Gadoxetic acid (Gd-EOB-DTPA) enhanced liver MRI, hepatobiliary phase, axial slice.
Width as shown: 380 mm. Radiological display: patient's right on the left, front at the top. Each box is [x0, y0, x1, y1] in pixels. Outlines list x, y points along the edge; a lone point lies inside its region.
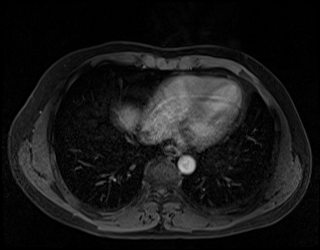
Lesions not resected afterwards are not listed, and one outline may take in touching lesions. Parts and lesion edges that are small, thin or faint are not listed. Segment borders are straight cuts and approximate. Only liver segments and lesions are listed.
Segment IV (left medial section): (130, 115). Segment VIII (right anterior section, superior): (124, 121).